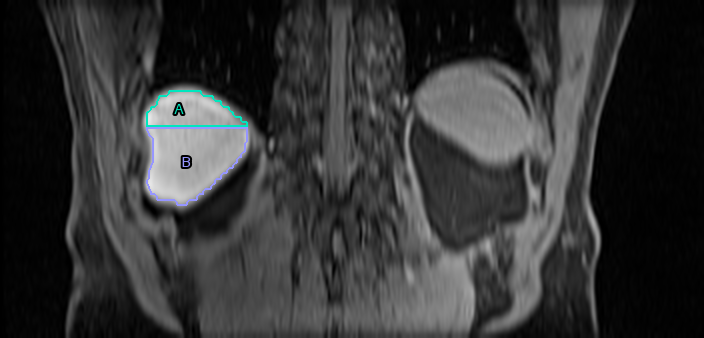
Liver MRI in the hepatobiliary phase after gadoxetic acid, coronal reformat, with lettered outlines.
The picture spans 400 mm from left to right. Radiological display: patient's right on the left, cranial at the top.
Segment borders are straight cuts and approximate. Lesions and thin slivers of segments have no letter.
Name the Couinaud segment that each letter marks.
A: S7
B: S6